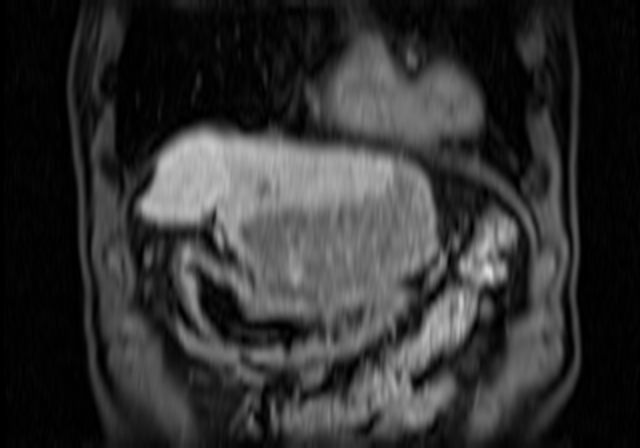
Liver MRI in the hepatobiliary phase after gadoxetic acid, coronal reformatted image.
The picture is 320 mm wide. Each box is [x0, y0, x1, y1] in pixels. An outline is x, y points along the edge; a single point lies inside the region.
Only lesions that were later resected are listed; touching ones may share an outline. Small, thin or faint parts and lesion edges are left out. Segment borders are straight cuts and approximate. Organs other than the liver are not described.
{"segment II": "(277, 160)", "segment III": "(309, 242)", "segment IV": "(193, 163)", "liver lesion": "[234, 161, 437, 307]; in segment III; longest diameter 108 mm here; darker than the surrounding parenchyma"}